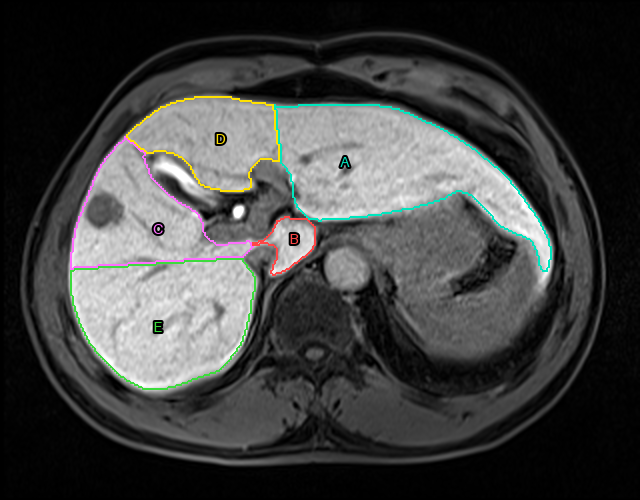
Gadoxetic acid (Gd-EOB-DTPA) enhanced liver MRI, hepatobiliary phase, axial image, with regions outlined and lettered.
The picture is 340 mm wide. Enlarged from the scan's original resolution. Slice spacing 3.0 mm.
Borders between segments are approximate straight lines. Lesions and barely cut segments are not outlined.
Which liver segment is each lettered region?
A: Couinaud segment III
B: Couinaud segment I
C: Couinaud segment VIII
D: Couinaud segment IV
E: Couinaud segment VII